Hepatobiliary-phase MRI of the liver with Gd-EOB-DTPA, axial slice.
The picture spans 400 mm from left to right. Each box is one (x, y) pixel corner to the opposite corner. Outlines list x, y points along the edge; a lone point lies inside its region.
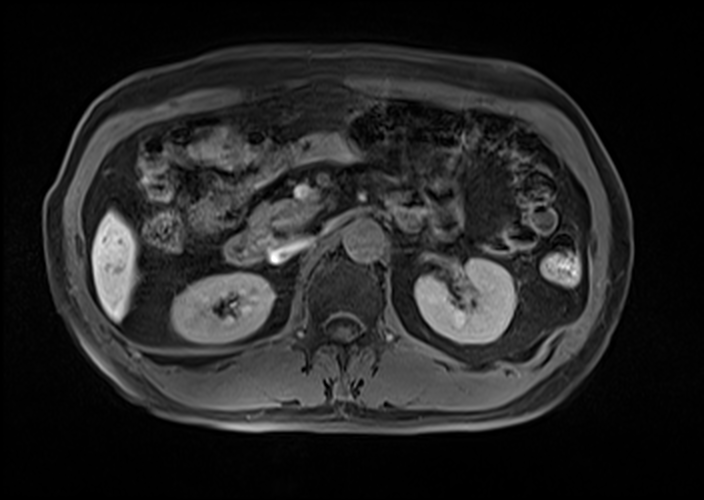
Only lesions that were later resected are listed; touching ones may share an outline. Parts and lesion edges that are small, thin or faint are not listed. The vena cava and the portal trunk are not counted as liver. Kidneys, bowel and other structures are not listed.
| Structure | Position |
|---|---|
| liver | outline 110,208 119,214 135,238 135,287 129,294 127,315 119,323 106,315 92,271 92,240 96,237 98,222 |
| right paraspinal muscle group (erector spinae) | outline 276,348 301,352 307,360 306,372 316,367 322,354 337,360 339,375 327,384 327,399 323,403 304,405 299,401 284,401 265,407 210,405 176,393 168,383 172,372 223,372 |
| left paraspinal muscle group (erector spinae) | outline 394,350 411,350 452,372 509,374 515,376 517,385 507,397 477,407 398,405 391,401 370,405 362,397 362,384 352,379 352,362 360,356 373,354 379,366 382,356 |